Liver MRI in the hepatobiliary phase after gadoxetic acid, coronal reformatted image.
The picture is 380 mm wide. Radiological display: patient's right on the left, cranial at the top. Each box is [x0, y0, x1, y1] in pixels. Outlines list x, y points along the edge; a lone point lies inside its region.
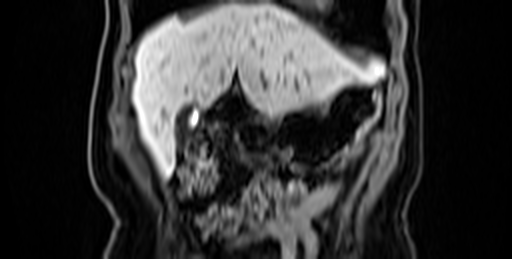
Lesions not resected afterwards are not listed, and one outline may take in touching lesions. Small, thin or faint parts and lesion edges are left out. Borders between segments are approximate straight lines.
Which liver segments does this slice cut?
Segments II, III, IV, V and VIII.
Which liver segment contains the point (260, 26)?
Segment II (left lateral section, superior).
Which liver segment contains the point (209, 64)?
Segment IV (left medial section).